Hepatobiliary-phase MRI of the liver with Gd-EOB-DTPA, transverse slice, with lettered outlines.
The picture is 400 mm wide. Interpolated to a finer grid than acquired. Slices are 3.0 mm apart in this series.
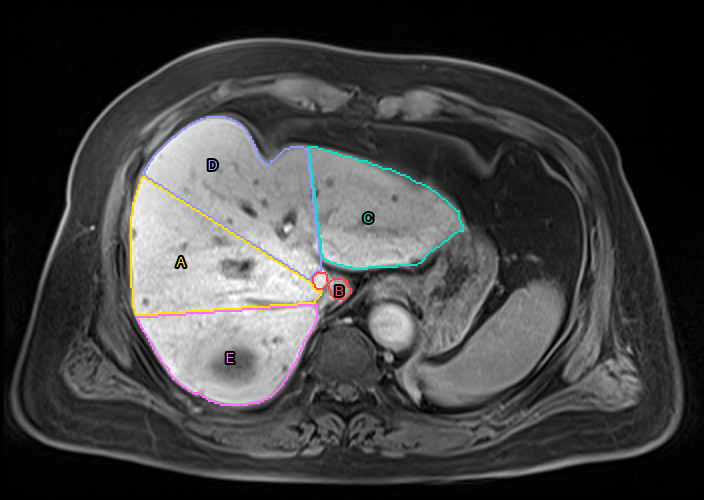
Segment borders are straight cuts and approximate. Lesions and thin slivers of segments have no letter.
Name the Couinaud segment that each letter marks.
A: segment VIII
B: segment I
C: segment II
D: segment IV
E: segment VII